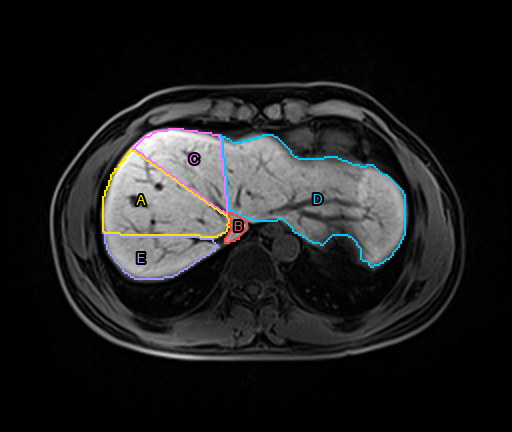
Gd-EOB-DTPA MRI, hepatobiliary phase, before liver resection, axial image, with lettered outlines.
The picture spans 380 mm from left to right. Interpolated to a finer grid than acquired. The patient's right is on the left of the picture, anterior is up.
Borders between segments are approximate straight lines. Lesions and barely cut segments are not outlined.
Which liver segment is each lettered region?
A: segment VIII
B: segment I
C: segment IV
D: segment II
E: segment VII